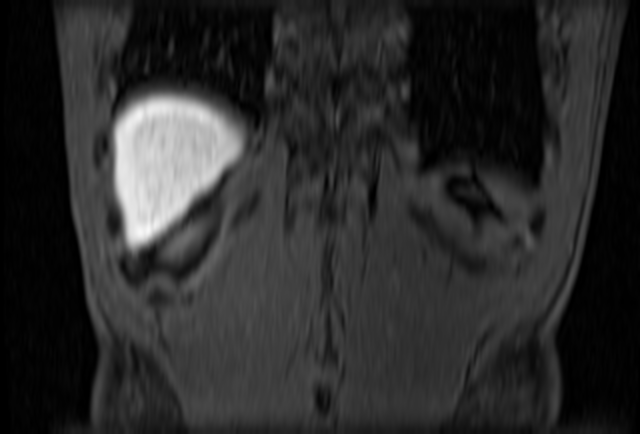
Hepatobiliary-phase MRI of the liver with Gd-EOB-DTPA, coronal reformat.
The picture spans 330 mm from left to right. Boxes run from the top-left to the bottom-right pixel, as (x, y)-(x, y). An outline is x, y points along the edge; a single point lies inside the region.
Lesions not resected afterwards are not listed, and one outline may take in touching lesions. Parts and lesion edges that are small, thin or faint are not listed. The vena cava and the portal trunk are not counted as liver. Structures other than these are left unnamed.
{"liver": "outline (178, 89) (181, 95) (208, 95) (235, 116) (241, 137) (239, 161) (226, 175) (217, 175) (210, 189) (195, 191) (180, 223) (169, 223) (150, 243) (129, 243) (122, 205) (114, 201) (112, 130) (129, 102) (138, 102) (141, 95) (176, 95)", "spleen": "outline (499, 197) (530, 197) (531, 201) (527, 211) (527, 215) (526, 216) (509, 216) (508, 211) (506, 209) (500, 208) (498, 201)"}
No lesion that was later resected is cut by this slice.